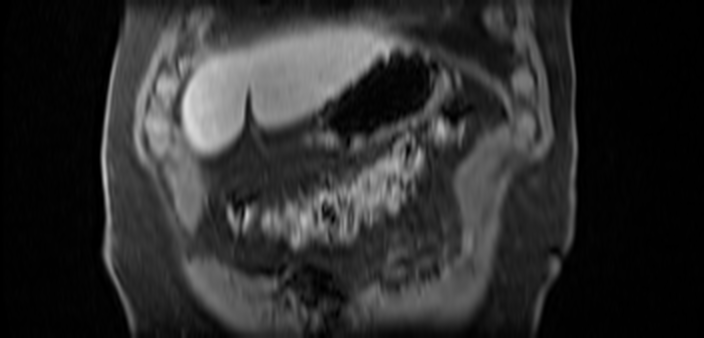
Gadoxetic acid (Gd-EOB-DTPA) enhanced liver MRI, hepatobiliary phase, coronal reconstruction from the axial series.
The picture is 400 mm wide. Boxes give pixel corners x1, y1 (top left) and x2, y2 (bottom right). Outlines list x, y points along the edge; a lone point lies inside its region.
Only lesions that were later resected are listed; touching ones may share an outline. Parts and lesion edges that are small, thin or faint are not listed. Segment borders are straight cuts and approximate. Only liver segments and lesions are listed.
Segment II: (334, 55). Segment III: (273, 105). Segment IV: (213, 107).